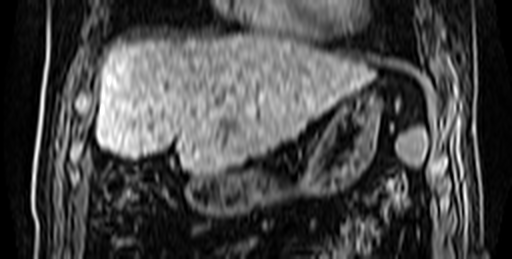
Gd-EOB-DTPA MRI, hepatobiliary phase, before liver resection, coronal reformatted image.
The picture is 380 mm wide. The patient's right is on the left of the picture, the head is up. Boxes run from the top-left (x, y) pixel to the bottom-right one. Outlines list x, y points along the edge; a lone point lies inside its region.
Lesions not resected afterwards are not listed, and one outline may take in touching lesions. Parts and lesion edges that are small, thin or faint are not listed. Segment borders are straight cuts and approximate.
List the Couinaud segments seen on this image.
Segments 2, 3 and 4.
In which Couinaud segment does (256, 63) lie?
Segment 2.
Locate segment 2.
(184, 32) to (373, 92).
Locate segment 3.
(174, 93) to (343, 173).